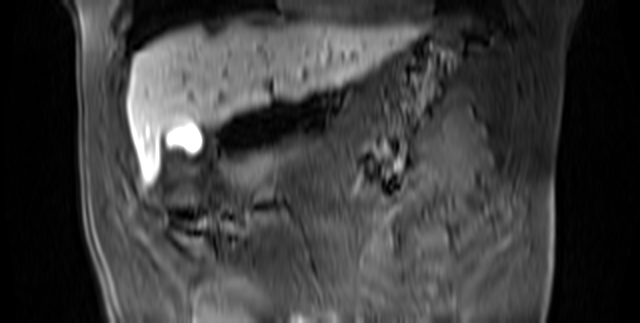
Preoperative liver MRI, hepatobiliary phase (gadoxetate), coronal reformat.
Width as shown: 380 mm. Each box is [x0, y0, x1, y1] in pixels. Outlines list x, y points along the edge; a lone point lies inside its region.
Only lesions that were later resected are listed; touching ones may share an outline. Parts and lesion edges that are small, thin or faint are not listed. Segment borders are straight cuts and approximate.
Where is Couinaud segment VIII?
Outline 153,41 153,60 151,62 153,85 147,88 145,96 151,98 151,101 155,103 155,106 159,109 159,111 128,112 132,62 136,52 144,51 147,46 152,44.
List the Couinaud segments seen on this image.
Couinaud segments II, III, IV, V and VIII.
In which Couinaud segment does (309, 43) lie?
Couinaud segment II.
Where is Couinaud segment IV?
Outline 232,21 273,26 273,70 281,75 267,83 269,101 233,112 222,122 195,122 192,117 164,122 146,96 154,85 154,41 188,26 201,26 216,36.